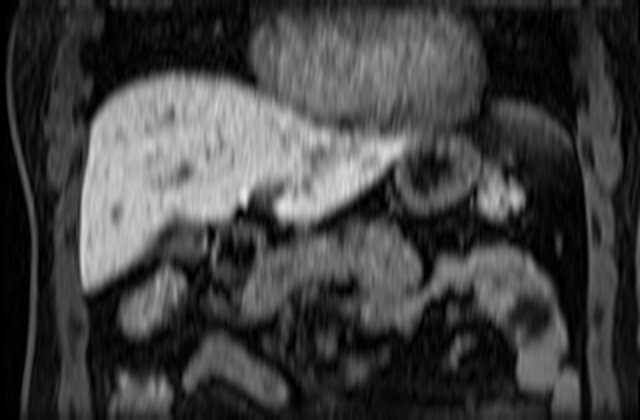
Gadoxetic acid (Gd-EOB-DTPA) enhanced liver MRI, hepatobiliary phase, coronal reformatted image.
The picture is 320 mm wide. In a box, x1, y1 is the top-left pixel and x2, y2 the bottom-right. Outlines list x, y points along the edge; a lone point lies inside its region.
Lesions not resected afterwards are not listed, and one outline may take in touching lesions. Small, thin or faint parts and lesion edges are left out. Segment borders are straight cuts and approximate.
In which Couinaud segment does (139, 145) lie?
Segment 8.
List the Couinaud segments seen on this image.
Segments 2, 3, 4, 5 and 8.
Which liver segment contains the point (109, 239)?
Segment 5.
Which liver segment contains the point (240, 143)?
Segment 4.